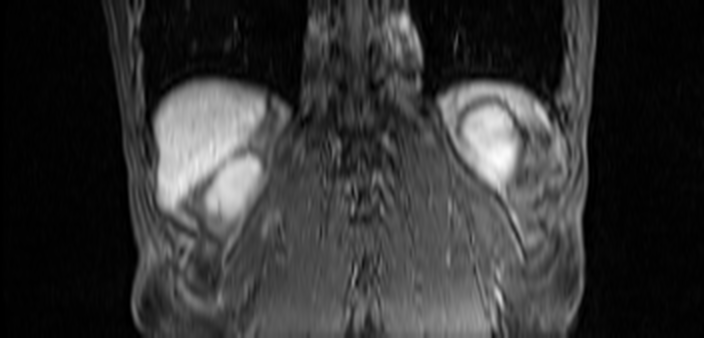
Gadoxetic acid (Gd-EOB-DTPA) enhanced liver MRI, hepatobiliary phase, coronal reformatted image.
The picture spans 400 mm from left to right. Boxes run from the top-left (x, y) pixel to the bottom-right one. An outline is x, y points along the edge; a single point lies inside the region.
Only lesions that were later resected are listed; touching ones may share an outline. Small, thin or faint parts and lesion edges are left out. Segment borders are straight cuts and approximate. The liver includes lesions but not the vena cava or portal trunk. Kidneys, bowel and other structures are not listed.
The liver occupies (152, 74) to (267, 210).